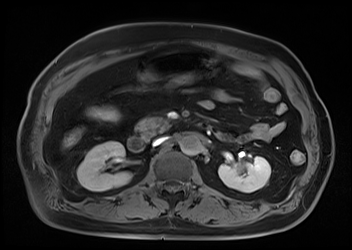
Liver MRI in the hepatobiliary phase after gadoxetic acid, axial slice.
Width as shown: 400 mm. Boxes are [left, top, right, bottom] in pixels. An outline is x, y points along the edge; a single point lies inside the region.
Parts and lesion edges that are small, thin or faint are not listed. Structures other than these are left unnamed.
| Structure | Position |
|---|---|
| right paraspinal muscle group (erector spinae) | outline 131,195 140,195 149,205 153,204 151,203 152,198 161,200 168,207 153,218 129,217 117,221 97,217 86,211 86,207 90,204 107,203 119,206 122,199 |
| left paraspinal muscle group (erector spinae) | outline 205,197 221,202 226,209 232,205 250,207 257,211 257,215 253,219 242,222 217,224 213,222 215,220 213,218 205,223 200,223 183,218 176,211 178,203 189,200 192,208 |